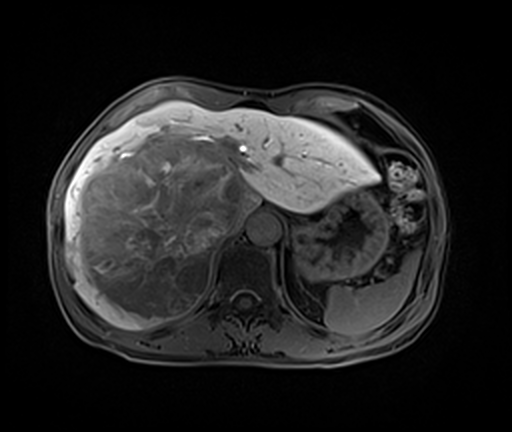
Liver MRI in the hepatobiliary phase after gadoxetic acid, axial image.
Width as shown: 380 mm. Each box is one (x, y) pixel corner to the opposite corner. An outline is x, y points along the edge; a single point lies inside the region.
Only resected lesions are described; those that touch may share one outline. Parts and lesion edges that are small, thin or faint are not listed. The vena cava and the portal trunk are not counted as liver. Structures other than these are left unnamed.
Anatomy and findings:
- Liver: (66, 102) to (381, 329)
- Spleen: outline 414,250 419,250 421,255 411,287 403,303 385,321 371,329 351,333 340,333 330,327 326,319 326,298 334,286 350,292 379,286 402,269
- Liver lesion: (82, 140) to (243, 325); measuring 143 mm on this slice; darker than the surrounding parenchyma